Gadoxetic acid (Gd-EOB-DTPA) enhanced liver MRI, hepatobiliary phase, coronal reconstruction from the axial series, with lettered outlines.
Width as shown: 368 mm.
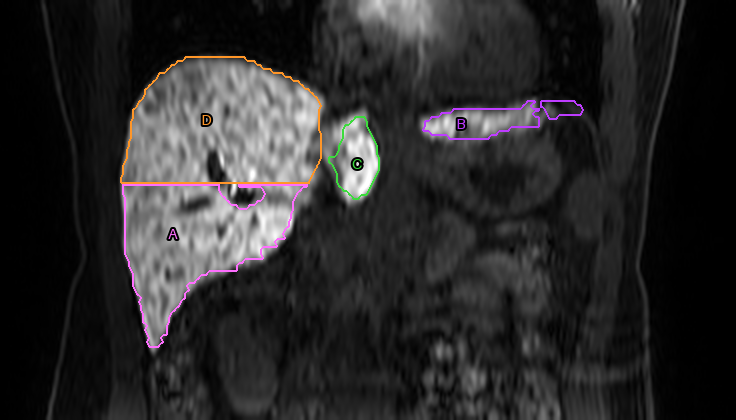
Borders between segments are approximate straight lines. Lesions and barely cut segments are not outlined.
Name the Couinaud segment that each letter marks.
A: segment V
B: segment II
C: segment I
D: segment VIII